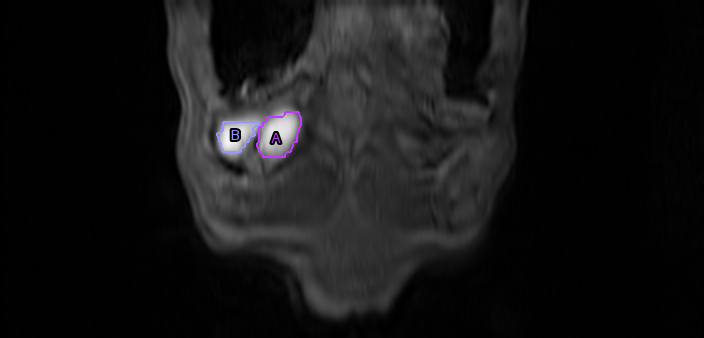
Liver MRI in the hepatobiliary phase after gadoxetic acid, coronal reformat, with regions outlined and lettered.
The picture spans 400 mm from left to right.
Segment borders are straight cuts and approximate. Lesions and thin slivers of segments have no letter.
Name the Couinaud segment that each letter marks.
A: segment III
B: segment IV